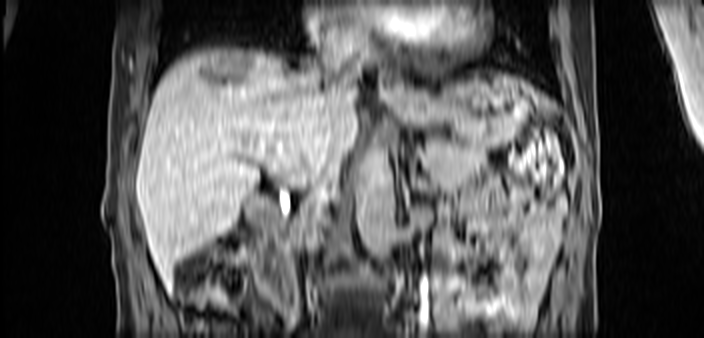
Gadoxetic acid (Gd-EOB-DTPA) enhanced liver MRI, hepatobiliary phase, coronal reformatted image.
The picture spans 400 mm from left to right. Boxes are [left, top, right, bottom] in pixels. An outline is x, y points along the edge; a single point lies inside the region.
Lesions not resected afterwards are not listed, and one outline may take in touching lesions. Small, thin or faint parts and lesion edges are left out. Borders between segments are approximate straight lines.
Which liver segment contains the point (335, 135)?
Segment I (caudate lobe).
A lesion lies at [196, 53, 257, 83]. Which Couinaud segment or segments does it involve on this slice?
Segment VIII.
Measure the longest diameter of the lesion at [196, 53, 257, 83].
About 35 mm.
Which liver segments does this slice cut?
Segments I, V and VIII.
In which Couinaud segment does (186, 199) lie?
Segment V (right anterior section, inferior).
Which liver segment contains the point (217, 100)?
Segment VIII (right anterior section, superior).